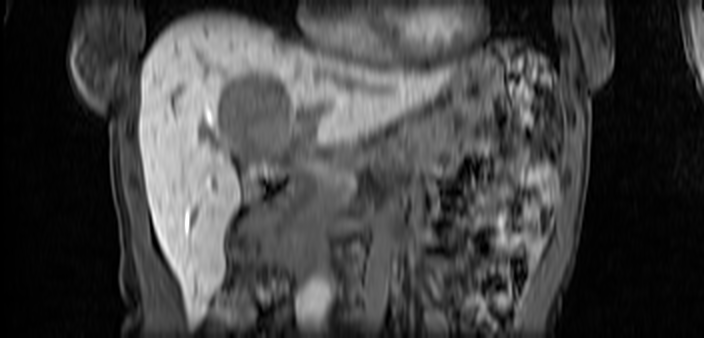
Hepatobiliary-phase MRI of the liver with Gd-EOB-DTPA, coronal reformat.
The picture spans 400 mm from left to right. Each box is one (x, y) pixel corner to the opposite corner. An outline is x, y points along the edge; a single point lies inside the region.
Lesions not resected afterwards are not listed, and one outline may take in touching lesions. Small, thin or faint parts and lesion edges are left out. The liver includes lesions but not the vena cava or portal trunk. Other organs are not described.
The liver is seen at outline 198,11 233,11 239,21 264,26 275,48 317,48 319,63 360,63 363,74 451,72 430,99 372,136 319,147 322,112 313,110 291,128 288,152 233,152 241,188 221,244 223,283 211,291 207,315 186,326 182,286 154,230 138,128 148,54 169,26. The liver lesion is seen at (218, 74) to (295, 152), measuring 54 mm on this slice, hypointense to the surrounding liver.